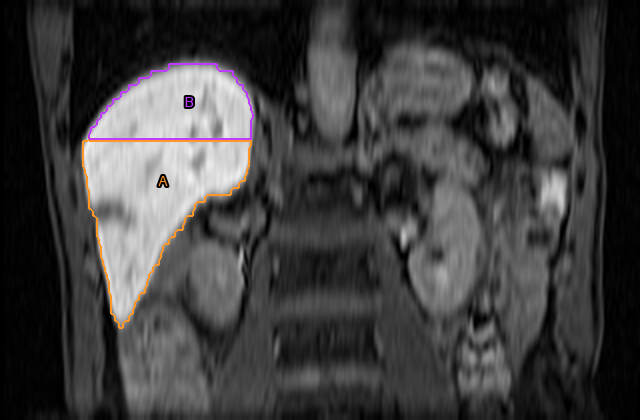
Gd-EOB-DTPA MRI, hepatobiliary phase, before liver resection, coronal reformatted image, with regions outlined and lettered.
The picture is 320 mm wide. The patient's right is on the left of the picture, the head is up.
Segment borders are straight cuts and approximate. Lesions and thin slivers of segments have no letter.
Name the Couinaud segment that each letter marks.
A: segment VI
B: segment VII